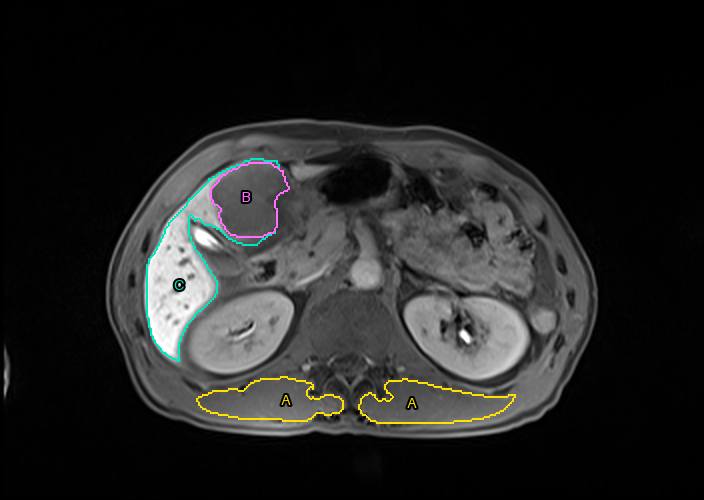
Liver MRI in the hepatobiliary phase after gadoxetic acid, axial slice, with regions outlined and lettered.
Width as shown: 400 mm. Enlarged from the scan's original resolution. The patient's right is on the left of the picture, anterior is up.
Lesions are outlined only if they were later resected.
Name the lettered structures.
A: back muscle group (paraspinal)
B: lesion (later resected)
C: liver